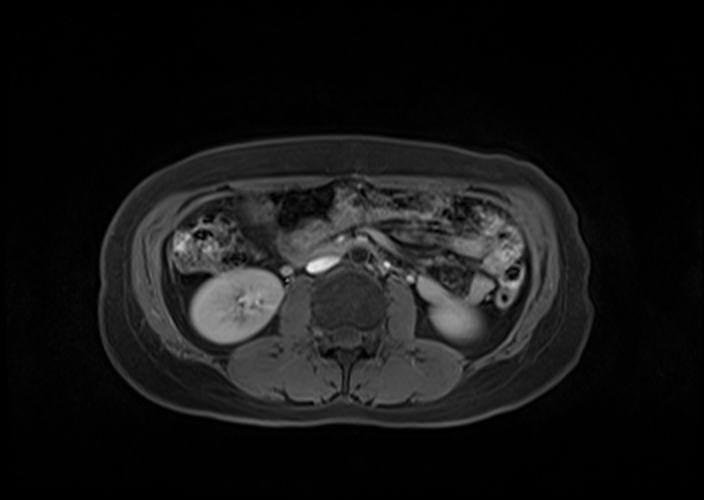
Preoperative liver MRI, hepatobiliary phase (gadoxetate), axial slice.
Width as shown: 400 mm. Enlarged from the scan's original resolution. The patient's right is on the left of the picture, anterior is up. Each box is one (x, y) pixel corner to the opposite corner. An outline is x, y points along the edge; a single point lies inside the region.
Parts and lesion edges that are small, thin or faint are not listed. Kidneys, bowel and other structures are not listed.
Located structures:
- Right paraspinal muscle group: (228, 354) to (341, 401)
- Left paraspinal muscle group: (350, 356) to (461, 403)